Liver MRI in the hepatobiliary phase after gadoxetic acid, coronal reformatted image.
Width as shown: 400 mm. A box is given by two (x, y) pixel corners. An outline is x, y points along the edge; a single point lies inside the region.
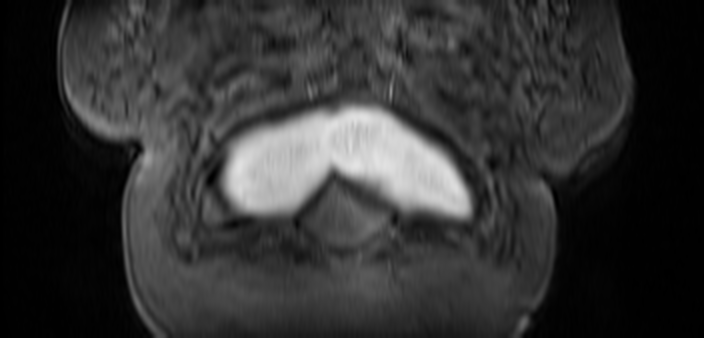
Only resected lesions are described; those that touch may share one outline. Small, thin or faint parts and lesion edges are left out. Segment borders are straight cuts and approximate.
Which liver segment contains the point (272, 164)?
Segment IV (left medial section).
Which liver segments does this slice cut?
Segments II, III and IV.
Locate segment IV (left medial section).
(216, 95)-(361, 210).
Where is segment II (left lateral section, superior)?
(344, 100)-(439, 142).
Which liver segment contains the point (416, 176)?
Segment III (left lateral section, inferior).